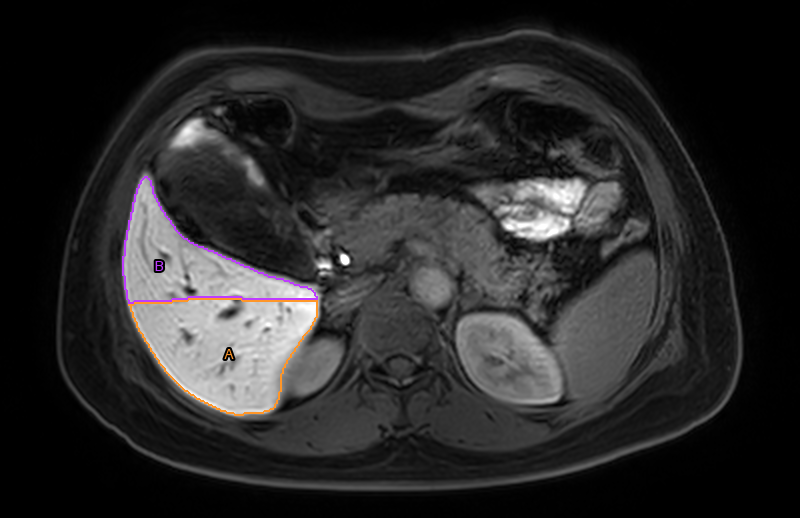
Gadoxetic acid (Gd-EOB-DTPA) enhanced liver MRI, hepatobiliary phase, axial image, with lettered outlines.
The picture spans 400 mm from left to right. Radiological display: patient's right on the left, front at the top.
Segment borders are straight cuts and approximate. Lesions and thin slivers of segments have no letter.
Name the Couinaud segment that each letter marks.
A: S6
B: S5